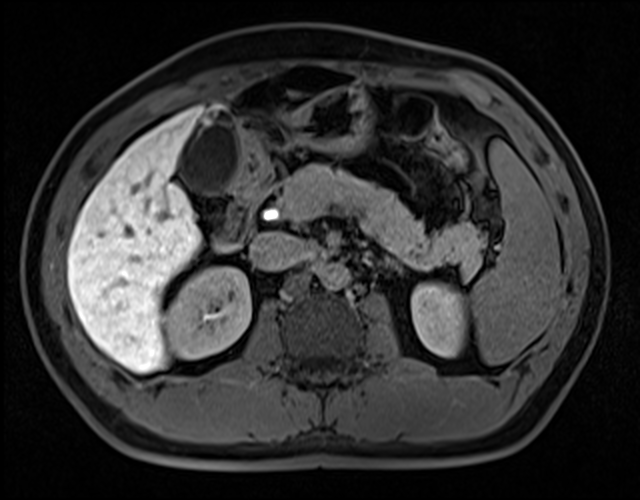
Liver MRI in the hepatobiliary phase after gadoxetic acid, transverse slice.
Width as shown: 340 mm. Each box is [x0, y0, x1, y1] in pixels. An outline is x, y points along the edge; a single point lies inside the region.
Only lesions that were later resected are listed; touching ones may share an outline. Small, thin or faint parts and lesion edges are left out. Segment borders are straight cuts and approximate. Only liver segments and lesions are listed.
{"S4": "outline 192,108 199,108 199,115 195,118 195,121 189,130 189,135 184,139 172,118 175,118", "S5": "[74, 120, 199, 243]", "S6": "[68, 234, 197, 371]"}
No lesion that was later resected is cut by this slice.